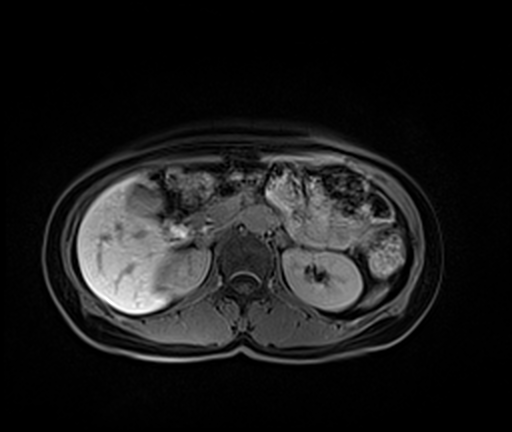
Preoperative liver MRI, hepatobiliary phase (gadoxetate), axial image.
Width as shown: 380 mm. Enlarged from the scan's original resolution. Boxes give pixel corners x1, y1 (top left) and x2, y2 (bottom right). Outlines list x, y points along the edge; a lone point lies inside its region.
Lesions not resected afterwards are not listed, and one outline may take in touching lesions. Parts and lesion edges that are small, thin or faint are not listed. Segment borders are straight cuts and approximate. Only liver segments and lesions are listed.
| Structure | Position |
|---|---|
| segment V | outline 120,182 127,182 125,188 127,209 142,218 153,220 161,230 165,245 140,245 139,243 78,245 80,226 90,206 108,188 |
| segment VI | outline 94,244 165,246 165,257 153,278 153,289 165,303 145,313 128,313 102,299 84,279 78,259 78,246 |